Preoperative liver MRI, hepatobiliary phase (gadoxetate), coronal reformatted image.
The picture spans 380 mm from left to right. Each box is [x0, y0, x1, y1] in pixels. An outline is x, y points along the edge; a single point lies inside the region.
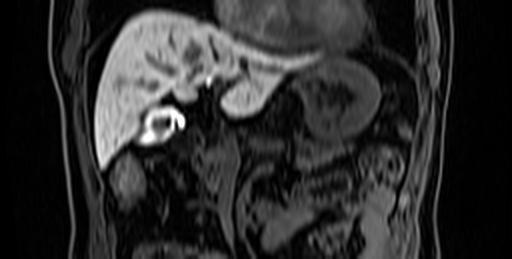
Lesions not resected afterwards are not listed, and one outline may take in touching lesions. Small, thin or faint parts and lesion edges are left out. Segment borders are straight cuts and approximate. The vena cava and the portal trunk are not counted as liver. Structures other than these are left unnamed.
The liver is seen at outline 149,8 182,12 200,24 212,24 226,32 239,45 273,57 313,53 317,59 283,72 261,108 249,116 226,112 222,98 232,87 230,80 191,84 182,100 167,92 141,114 137,132 101,165 94,110 104,65 124,25. The liver lesion is seen at [180, 45, 203, 68], lying in S8, longest diameter 20 mm here, darker than the surrounding parenchyma.